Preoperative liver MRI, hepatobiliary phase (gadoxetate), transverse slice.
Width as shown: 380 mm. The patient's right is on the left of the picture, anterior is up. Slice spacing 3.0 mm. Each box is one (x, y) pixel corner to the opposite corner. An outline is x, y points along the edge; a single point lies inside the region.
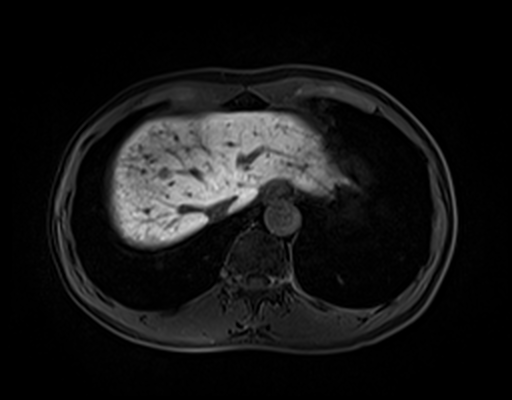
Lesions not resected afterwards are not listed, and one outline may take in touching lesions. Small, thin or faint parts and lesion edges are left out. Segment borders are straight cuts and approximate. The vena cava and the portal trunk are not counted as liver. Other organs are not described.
The liver is seen at (114, 112) to (351, 245). The lesion is seen at (158, 168) to (169, 179), lying in segment VIII, longest diameter 10 mm here, hypointense to the surrounding liver.